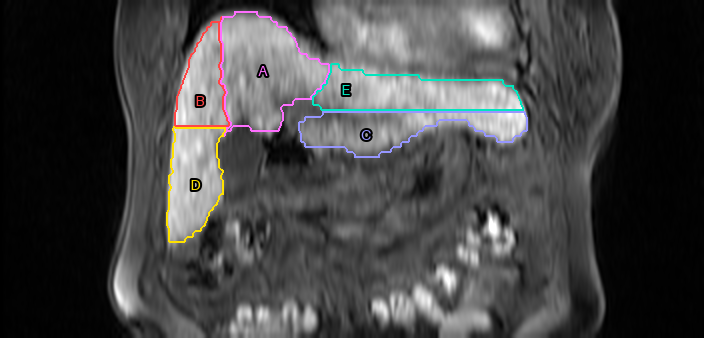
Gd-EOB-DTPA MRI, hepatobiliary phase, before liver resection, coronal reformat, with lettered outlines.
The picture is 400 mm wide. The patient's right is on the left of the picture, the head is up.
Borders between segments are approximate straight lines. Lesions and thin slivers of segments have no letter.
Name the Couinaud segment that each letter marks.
A: segment IV (left medial section)
B: segment VIII (right anterior section, superior)
C: segment III (left lateral section, inferior)
D: segment V (right anterior section, inferior)
E: segment II (left lateral section, superior)